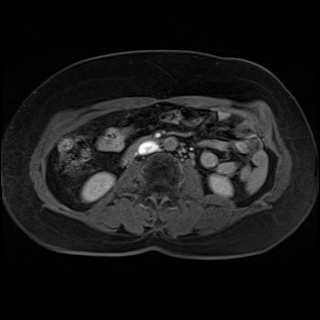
Preoperative liver MRI, hepatobiliary phase (gadoxetate), axial image.
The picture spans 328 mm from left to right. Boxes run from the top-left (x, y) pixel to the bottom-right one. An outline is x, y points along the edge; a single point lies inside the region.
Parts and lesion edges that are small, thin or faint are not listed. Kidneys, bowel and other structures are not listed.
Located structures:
- Right paraspinal muscle group: (88, 199) to (149, 233)
- Left paraspinal muscle group: (161, 202) to (232, 236)